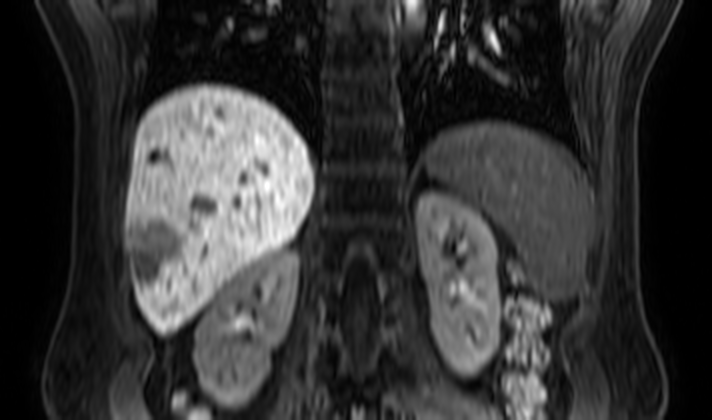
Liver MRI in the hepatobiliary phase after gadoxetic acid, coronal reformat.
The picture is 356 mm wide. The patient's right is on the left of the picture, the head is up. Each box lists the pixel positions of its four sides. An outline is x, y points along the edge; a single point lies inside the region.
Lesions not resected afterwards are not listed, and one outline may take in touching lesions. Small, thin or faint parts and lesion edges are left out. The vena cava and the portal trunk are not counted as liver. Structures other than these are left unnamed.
Liver: outline (191, 84) (234, 88) (274, 108) (305, 145) (313, 190) (295, 234) (286, 243) (235, 271) (184, 323) (170, 331) (159, 331) (136, 294) (128, 262) (130, 253) (122, 246) (128, 230) (126, 209) (134, 145) (146, 113) (165, 96). Spleen: outline (467, 124) (516, 124) (558, 148) (581, 181) (587, 209) (585, 274) (570, 295) (545, 295) (506, 229) (480, 203) (471, 203) (470, 195) (461, 195) (430, 174) (424, 158) (428, 149) (453, 128). Focal liver lesion 1 is seen at outline (141, 216) (156, 216) (171, 228) (176, 228) (181, 237) (177, 250) (183, 254) (161, 263) (159, 274) (150, 287) (140, 286) (130, 258) (132, 249) (128, 246) (130, 233) (138, 230) (130, 225), 37 mm across on this slice, hypointense relative to the liver. Focal liver lesion 2 is seen at outline (193, 192) (202, 192) (205, 196) (213, 197) (217, 205) (214, 215) (199, 215) (196, 211) (188, 210) (188, 201) (192, 198), 16 mm across on this slice, darker than the surrounding parenchyma.